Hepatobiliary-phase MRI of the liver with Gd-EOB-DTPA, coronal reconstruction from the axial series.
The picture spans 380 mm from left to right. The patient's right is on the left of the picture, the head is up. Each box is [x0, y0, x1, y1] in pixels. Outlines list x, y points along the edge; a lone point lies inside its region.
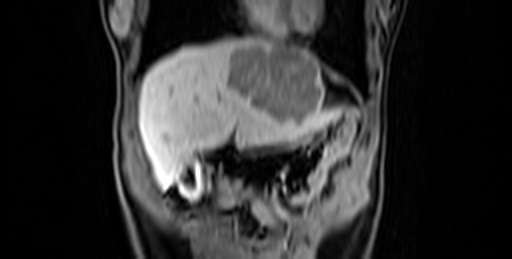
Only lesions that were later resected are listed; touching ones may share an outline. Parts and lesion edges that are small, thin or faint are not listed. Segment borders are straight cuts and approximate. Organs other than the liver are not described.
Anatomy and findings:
- S2: outline 249,36 260,36 262,40 280,40 283,45 311,45 307,51 319,57 319,79 323,94 321,104 240,104 240,41 247,40
- S3: outline 239,105 321,105 323,112 330,113 331,116 321,128 313,128 310,133 298,137 296,141 276,141 274,145 241,145 236,136
- S4: outline 213,40 239,41 241,71 237,120 229,136 218,145 187,153 184,130 176,116 176,90 184,79 188,49 192,45 210,45
- S5: outline 140,105 175,105 175,116 179,118 183,130 185,152 179,159 173,176 164,185 156,176 152,159 140,132
- S8: outline 178,49 187,51 183,61 183,79 175,90 175,104 140,104 144,78 152,65 156,65 162,57 170,57
- Focal liver lesion: outline 253,40 311,45 305,49 305,55 311,61 317,61 323,94 317,116 309,116 307,120 266,120 256,108 250,108 248,96 237,96 228,87 232,49 246,49; lying in S2 with extension into S3; 80 mm across on this slice; darker than the surrounding parenchyma